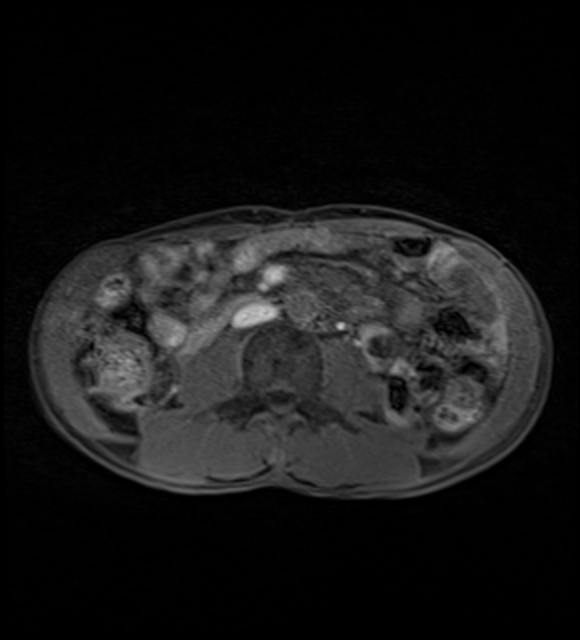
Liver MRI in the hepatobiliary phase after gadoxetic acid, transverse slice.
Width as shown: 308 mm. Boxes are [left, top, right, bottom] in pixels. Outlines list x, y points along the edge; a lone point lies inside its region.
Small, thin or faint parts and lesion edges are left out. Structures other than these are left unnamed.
The right paraspinal muscle group (erector spinae) occupies outline 210,420 225,420 240,430 265,430 275,442 275,459 268,463 262,457 261,471 229,479 212,477 209,473 205,477 160,473 136,461 136,452 148,440 178,428 203,426. The left paraspinal muscle group (erector spinae) occupies outline 328,424 348,432 391,438 409,448 417,458 419,477 413,483 401,485 332,485 300,477 294,469 296,462 290,455 288,442 298,432 315,436.